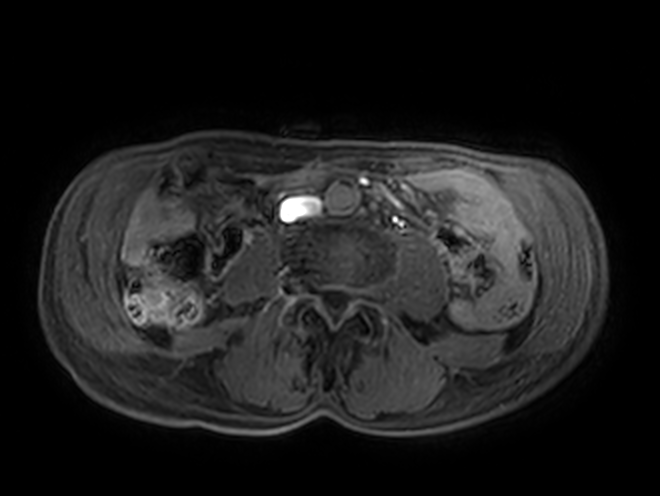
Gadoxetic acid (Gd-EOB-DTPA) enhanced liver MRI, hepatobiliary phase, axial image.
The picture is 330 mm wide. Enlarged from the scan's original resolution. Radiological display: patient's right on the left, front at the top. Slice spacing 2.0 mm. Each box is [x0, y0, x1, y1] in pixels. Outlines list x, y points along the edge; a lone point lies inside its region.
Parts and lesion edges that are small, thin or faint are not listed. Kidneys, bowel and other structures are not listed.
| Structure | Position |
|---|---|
| right paraspinal muscle group | [218, 318, 307, 411] |
| left paraspinal muscle group | [350, 322, 443, 417] |